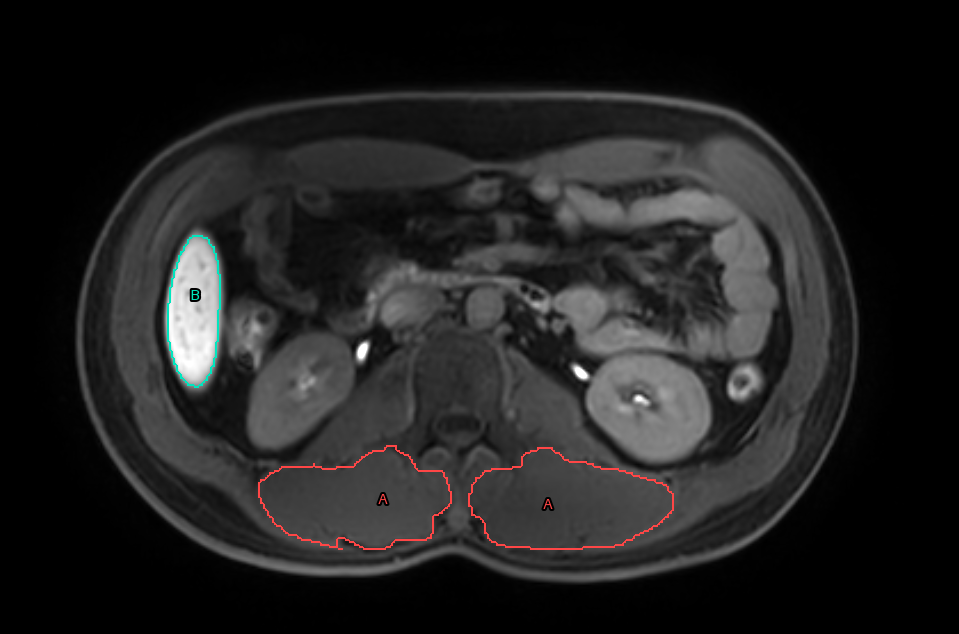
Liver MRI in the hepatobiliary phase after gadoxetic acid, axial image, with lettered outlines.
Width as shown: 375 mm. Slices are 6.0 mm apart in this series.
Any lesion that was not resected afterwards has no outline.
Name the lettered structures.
A: paraspinal musculature
B: liver